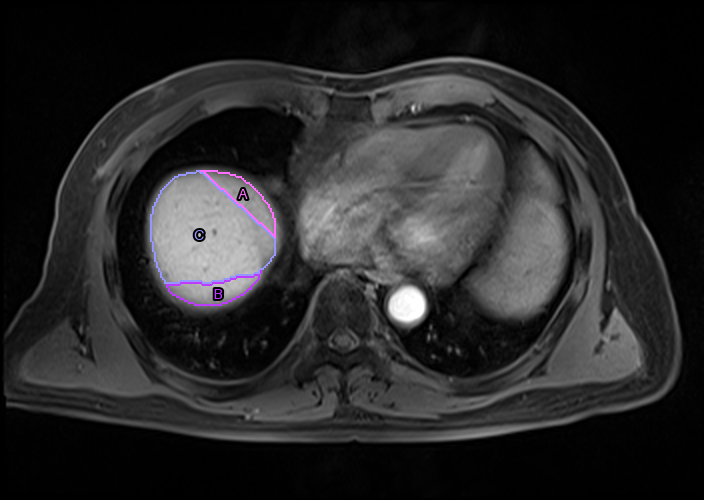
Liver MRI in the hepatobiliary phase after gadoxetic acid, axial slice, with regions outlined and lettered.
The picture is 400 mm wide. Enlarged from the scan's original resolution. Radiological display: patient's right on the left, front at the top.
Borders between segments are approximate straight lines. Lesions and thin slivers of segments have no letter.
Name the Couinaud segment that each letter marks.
A: S4
B: S7
C: S8